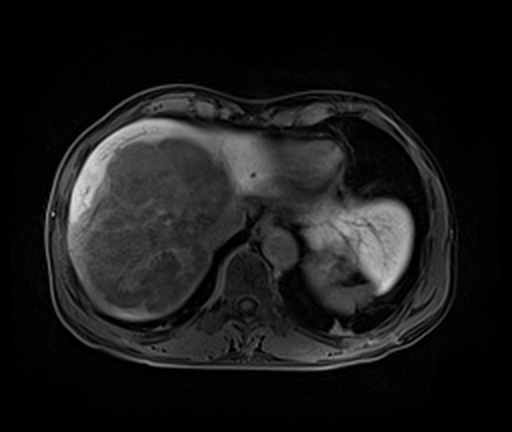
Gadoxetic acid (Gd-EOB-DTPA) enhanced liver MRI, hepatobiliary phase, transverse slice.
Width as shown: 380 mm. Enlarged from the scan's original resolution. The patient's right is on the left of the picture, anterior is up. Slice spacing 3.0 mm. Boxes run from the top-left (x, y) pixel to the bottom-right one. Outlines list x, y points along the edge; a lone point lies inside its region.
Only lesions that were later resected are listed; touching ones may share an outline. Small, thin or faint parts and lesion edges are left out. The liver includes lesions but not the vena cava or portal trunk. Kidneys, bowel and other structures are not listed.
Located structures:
- Liver: (70, 118) to (287, 319) and (302, 198) to (411, 295)
- Spleen: (326, 284) to (369, 311)
- Hepatic lesion: (84, 136) to (235, 313); longest diameter 142 mm here; hypointense to the surrounding liver